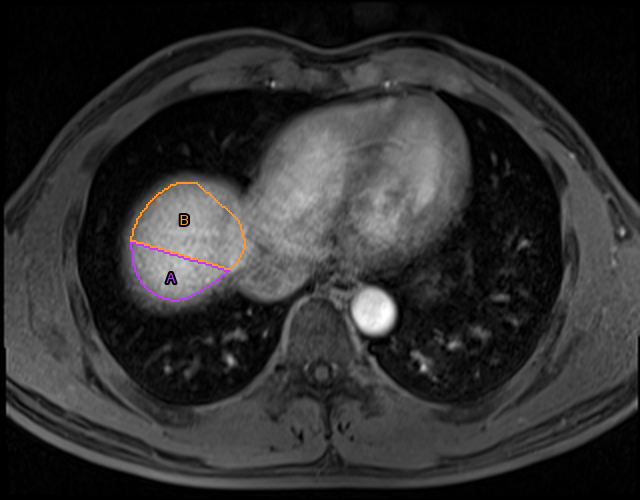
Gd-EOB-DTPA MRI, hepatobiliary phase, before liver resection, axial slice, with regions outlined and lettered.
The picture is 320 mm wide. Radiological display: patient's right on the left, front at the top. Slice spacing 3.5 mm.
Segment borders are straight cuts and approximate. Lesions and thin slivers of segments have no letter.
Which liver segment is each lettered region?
A: Couinaud segment VII
B: Couinaud segment VIII